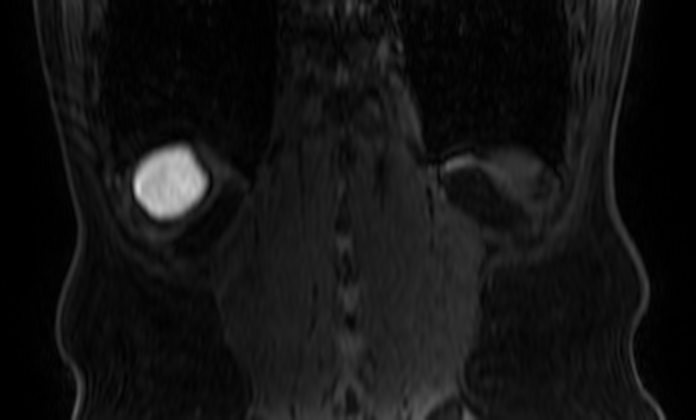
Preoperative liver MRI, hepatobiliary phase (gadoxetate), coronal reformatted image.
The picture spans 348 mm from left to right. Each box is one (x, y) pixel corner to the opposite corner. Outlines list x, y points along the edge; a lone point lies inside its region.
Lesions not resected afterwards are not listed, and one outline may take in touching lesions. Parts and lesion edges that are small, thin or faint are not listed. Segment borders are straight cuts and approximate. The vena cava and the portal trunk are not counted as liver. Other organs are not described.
Findings:
- Liver: outline 155,148 198,148 187,154 201,161 199,166 209,177 201,185 207,198 201,199 196,207 175,207 173,210 180,215 147,211 146,205 136,198 140,193 132,181 142,174 134,170 142,166 136,157 148,156
This slice passes through no resected lesion.